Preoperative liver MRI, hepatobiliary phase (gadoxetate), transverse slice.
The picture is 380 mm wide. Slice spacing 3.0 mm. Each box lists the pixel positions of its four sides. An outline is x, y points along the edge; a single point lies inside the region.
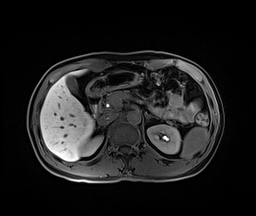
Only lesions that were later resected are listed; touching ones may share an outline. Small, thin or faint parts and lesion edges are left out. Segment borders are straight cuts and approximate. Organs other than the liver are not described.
{"Couinaud segment IV": "left=69, top=69, right=86, bottom=74", "Couinaud segment V": "left=40, top=78, right=92, bottom=123", "Couinaud segment VI": "left=41, top=124, right=93, bottom=161"}
This slice passes through no resected lesion.